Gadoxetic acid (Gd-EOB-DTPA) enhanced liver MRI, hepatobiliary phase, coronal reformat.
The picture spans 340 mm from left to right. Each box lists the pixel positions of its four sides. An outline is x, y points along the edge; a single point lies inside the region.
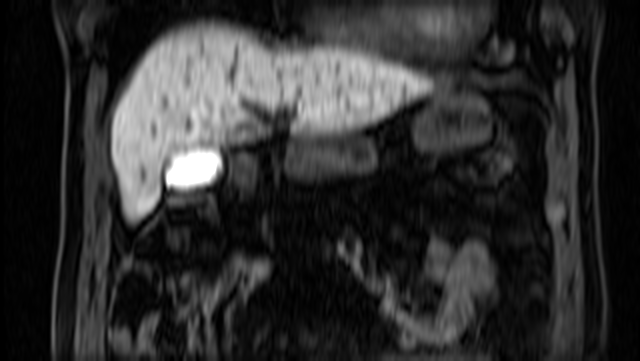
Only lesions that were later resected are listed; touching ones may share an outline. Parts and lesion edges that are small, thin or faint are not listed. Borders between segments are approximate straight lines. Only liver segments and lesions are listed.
Segment II: (350, 86). Segment III lies at (301, 129). Segment IV is seen at (235, 85). Segment V: (140, 183). Segment VIII: (154, 115).